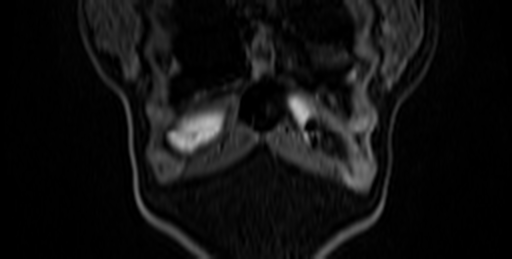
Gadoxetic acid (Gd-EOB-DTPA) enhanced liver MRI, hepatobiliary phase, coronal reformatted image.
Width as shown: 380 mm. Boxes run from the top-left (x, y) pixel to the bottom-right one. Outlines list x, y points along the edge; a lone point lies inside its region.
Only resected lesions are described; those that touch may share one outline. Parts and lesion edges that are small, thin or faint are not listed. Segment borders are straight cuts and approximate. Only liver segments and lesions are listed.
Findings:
- Segment II (left lateral section, superior): (297, 105)
- Segment III (left lateral section, inferior): outline 199,115 220,115 221,126 210,139 204,139 202,143 193,143 188,132 184,130 184,124 189,119 197,119
- Segment IV (left medial section): outline 183,127 183,130 187,132 193,144 192,147 181,147 174,138 176,132 180,132
No lesion that was later resected is cut by this slice.